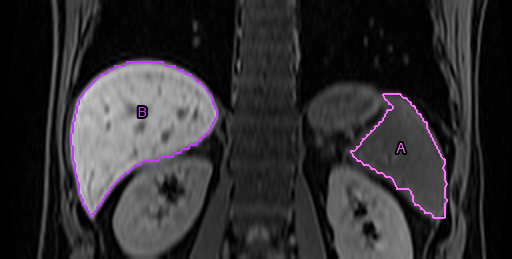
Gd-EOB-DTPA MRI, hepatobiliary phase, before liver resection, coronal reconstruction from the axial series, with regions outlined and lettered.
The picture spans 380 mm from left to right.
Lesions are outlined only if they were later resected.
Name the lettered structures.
A: spleen
B: liver